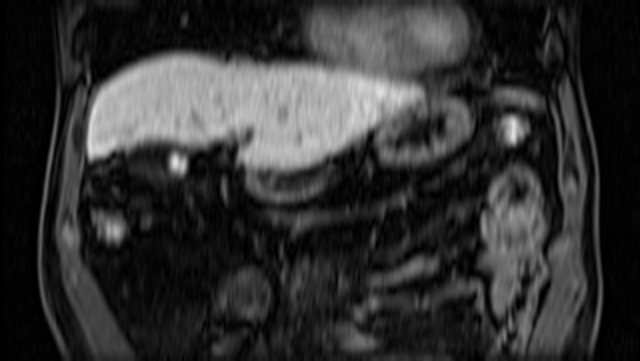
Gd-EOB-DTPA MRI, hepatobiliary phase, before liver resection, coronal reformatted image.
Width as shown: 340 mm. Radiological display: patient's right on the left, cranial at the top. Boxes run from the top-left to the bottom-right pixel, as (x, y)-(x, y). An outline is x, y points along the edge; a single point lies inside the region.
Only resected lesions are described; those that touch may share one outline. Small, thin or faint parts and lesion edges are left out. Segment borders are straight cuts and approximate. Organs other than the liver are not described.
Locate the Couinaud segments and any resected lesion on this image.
Segment II: outline (292, 62) (382, 68) (399, 79) (414, 79) (425, 94) (422, 101) (395, 106) (360, 140) (242, 140) (243, 135) (260, 130) (284, 105) (284, 91) (292, 88). Segment III is seen at (234, 141)-(351, 168). Segment IV occupies (140, 51)-(291, 146). Segment VIII lies at (86, 57)-(139, 157).
No lesion that was later resected is cut by this slice.